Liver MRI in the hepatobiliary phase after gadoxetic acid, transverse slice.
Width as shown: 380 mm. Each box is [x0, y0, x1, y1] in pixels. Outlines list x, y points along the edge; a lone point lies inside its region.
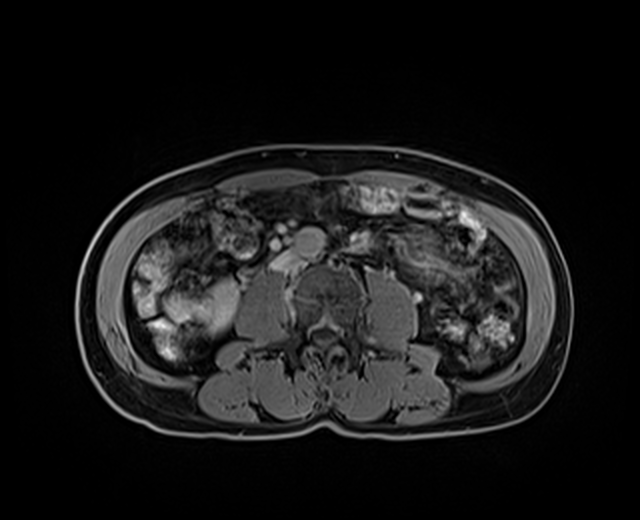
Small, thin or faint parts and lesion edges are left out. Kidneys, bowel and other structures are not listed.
The right paraspinal muscle group (erector spinae) is seen at [200, 360, 319, 421]. The left paraspinal muscle group (erector spinae) occupies [330, 360, 449, 425].